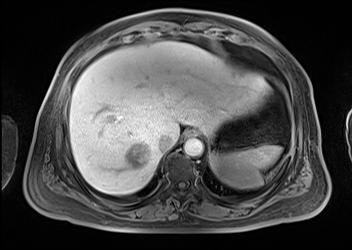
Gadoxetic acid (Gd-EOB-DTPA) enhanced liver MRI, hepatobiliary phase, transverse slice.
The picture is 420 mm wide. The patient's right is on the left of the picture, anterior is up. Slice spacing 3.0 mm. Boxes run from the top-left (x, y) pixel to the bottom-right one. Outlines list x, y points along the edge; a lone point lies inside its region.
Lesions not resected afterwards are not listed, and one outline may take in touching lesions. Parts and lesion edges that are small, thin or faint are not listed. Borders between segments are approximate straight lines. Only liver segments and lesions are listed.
S1 lies at outline 169,121 178,124 179,127 179,135 174,143 172,143 169,136 161,128 161,126 164,123. S2 lies at outline 160,42 183,43 204,50 240,77 247,75 261,77 269,87 269,93 252,111 245,114 230,115 217,129 208,135 206,135 197,125 179,124 172,121 168,106. S4: outline 159,42 170,120 159,126 81,75 94,61 108,53 112,53 126,47 154,44. S7 is seen at outline 150,147 158,147 161,153 157,164 142,187 127,192 104,192 94,187 85,179 73,156. S8: outline 80,76 90,81 106,93 115,97 119,101 134,111 135,110 159,127 160,126 161,130 157,140 157,146 73,155 71,151 69,114 73,91. The lesion occupies outline 136,141 145,142 150,147 151,154 142,166 137,168 128,168 127,164 124,162 124,153 128,147, in S7, partly also S8, measuring 38 mm on this slice, hypointense relative to the liver.